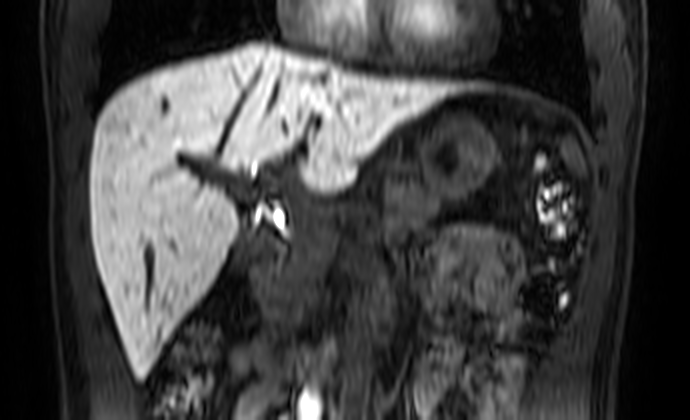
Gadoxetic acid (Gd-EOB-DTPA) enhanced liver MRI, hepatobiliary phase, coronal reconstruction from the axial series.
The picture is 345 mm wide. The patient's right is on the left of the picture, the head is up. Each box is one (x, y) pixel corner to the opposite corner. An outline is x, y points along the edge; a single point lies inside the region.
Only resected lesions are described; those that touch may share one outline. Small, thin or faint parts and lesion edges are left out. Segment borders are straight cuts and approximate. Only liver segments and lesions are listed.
S1 is seen at outline 312,140 321,148 334,148 357,160 351,182 340,191 313,191 304,182 298,165 308,154. S2 occupies (312, 68) to (487, 139). S3: outline 314,140 377,140 377,142 366,155 355,159 344,151 337,151 334,147 321,147. S4: outline 276,48 289,56 314,60 323,70 311,131 299,135 284,151 272,155 270,141 278,94. S5 occupies (90, 168) to (237, 379). S8 lies at (90, 44) to (277, 167).
No resected lesion lies on this slice.